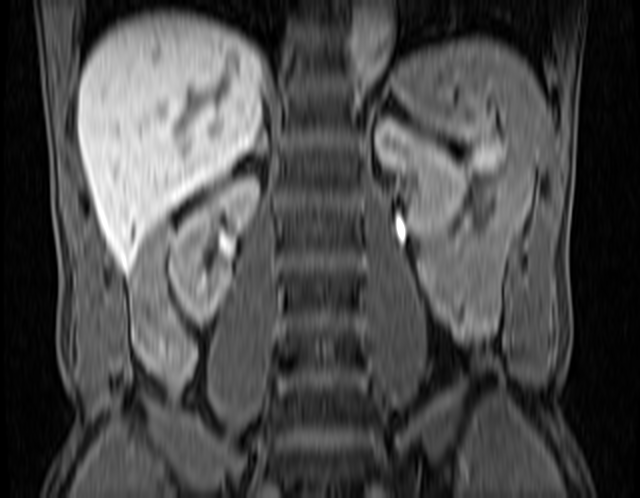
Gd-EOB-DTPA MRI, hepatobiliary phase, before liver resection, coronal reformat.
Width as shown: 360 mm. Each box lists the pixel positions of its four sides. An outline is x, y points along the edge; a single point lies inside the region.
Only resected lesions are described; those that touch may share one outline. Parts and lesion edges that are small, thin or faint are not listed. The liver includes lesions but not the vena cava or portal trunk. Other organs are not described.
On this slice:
- Liver: outline (143, 12) (198, 12) (201, 19) (242, 37) (249, 50) (257, 51) (263, 122) (249, 154) (237, 157) (224, 180) (181, 198) (166, 223) (151, 225) (137, 250) (137, 266) (125, 273) (106, 253) (106, 238) (100, 235) (72, 101) (100, 38)
- Spleen: outline (439, 44) (502, 44) (521, 57) (547, 113) (532, 173) (508, 172) (514, 144) (498, 92) (411, 88) (415, 100) (454, 106) (460, 130) (439, 130) (394, 98) (393, 75) (444, 79) (447, 68) (428, 54)
No resected lesion lies on this slice.